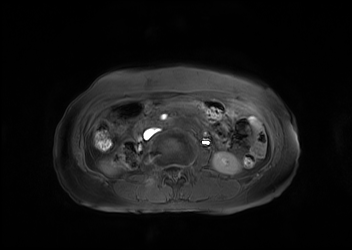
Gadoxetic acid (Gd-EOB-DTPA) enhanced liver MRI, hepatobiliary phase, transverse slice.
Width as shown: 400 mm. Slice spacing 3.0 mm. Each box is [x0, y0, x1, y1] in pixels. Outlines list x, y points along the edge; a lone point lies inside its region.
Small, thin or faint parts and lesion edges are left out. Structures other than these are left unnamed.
The right back muscle group (paraspinal) lies at (149, 191). The left back muscle group (paraspinal) is seen at (218, 188).